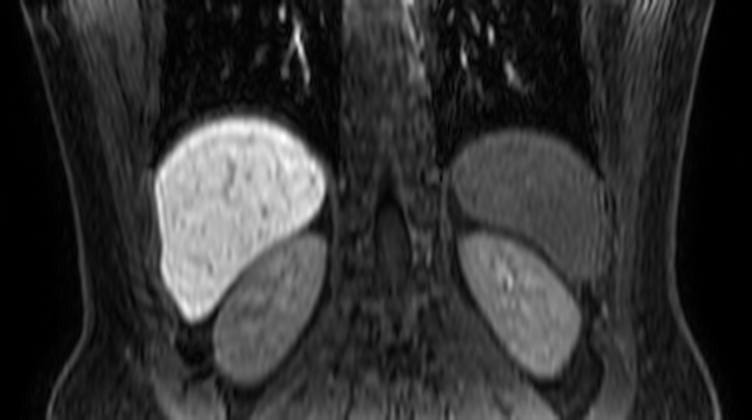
Hepatobiliary-phase MRI of the liver with Gd-EOB-DTPA, coronal reformat.
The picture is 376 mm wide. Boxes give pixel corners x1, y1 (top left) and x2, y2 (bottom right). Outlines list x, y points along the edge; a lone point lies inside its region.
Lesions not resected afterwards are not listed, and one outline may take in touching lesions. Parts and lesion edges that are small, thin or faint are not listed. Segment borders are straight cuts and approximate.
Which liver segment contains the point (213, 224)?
Segment VI (right posterior section, inferior).
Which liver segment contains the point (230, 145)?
Segment VII (right posterior section, superior).
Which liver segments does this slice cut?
Segments VI and VII.
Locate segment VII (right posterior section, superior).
x1=162 y1=120 x2=319 y2=171.